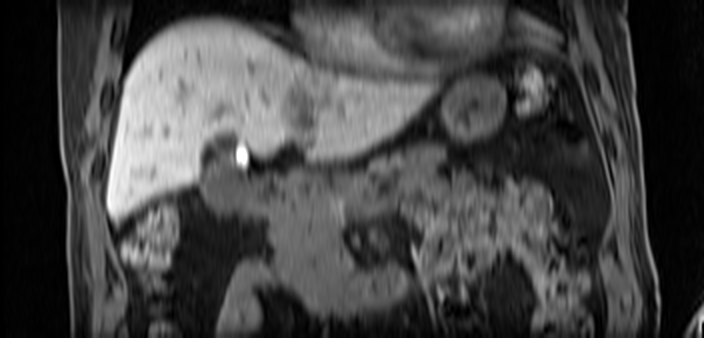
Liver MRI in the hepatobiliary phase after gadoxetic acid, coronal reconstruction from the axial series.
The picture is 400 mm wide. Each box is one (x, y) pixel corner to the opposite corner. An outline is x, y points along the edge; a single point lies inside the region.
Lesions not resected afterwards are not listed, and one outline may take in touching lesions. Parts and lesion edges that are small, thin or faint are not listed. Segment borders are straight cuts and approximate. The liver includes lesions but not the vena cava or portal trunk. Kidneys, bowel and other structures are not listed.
{"liver": "outline 195,16 236,21 237,32 266,37 302,58 311,74 396,79 433,85 433,93 394,136 330,163 306,162 302,149 315,142 282,142 269,157 250,157 238,136 215,136 198,179 155,194 115,226 106,191 130,64 169,26", "lesion": "outline 290,85 305,85 305,93 309,104 315,112 315,125 312,131 292,130 290,120 292,107 288,93; located in segment IV; measuring 29 mm on this slice; darker than the surrounding parenchyma"}